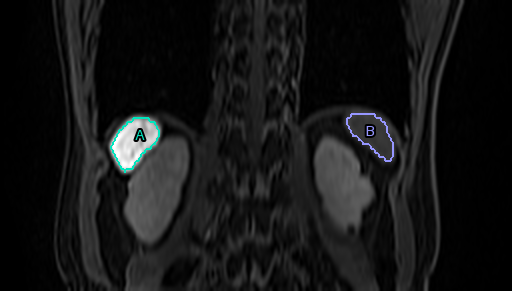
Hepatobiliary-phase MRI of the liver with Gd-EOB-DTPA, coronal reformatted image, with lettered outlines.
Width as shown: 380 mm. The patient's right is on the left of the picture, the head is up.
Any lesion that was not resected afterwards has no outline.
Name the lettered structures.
A: liver
B: spleen